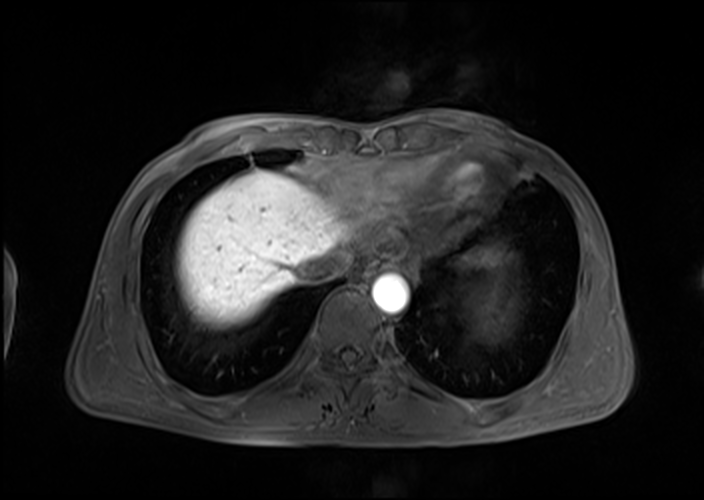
Liver MRI in the hepatobiliary phase after gadoxetic acid, axial slice.
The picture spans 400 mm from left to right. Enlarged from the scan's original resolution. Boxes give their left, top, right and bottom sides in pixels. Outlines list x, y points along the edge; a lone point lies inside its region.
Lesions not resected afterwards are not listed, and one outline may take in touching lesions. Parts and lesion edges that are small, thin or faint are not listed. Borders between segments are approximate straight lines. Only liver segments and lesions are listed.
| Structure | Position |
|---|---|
| Couinaud segment IV | (327, 229) |
| Couinaud segment VII | (219, 293) |
| Couinaud segment VIII | (251, 221) |